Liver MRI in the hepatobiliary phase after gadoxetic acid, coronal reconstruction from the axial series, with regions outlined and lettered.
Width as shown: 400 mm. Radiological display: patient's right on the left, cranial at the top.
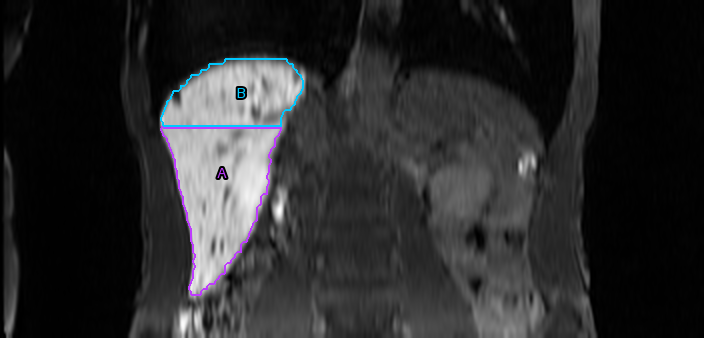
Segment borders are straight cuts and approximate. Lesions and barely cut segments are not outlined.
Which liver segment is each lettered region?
A: Couinaud segment VI
B: Couinaud segment VII